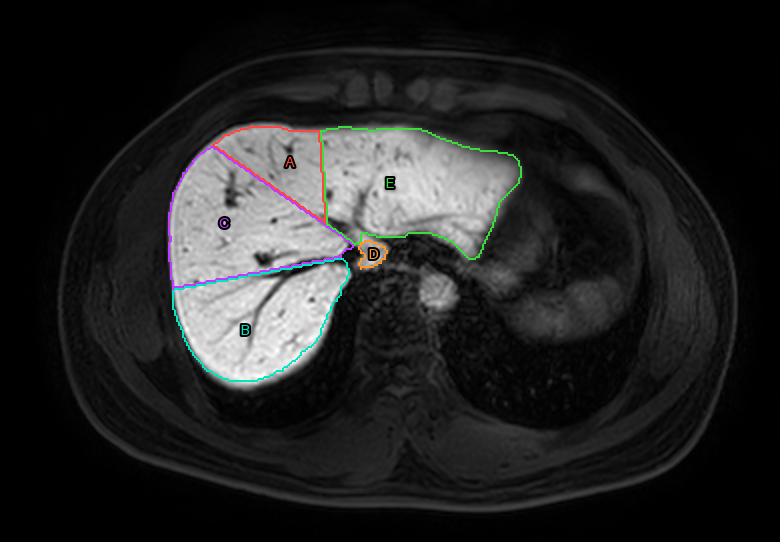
Preoperative liver MRI, hepatobiliary phase (gadoxetate), axial slice, with regions outlined and lettered.
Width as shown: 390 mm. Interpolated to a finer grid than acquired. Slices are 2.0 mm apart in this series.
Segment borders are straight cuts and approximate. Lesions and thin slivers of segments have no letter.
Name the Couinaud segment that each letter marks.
A: segment IV
B: segment VII
C: segment VIII
D: segment I
E: segment II